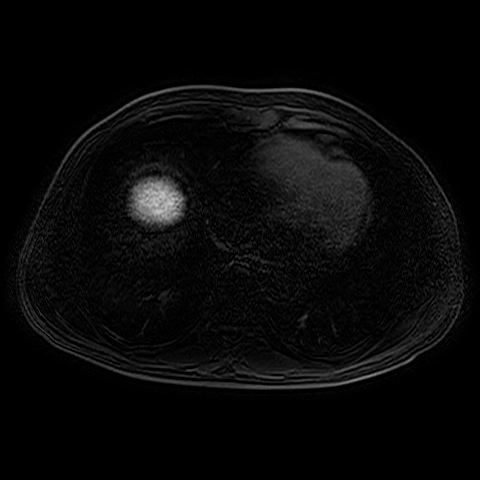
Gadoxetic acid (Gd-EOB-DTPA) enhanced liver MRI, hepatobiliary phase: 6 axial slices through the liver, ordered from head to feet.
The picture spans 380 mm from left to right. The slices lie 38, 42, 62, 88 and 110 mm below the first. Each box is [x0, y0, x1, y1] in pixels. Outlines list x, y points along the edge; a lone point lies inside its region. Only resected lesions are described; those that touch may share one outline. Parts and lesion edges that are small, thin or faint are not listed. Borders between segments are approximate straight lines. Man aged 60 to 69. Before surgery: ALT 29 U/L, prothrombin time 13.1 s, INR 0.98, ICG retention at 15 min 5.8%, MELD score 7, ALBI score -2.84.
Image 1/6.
Cuts segment VIII.
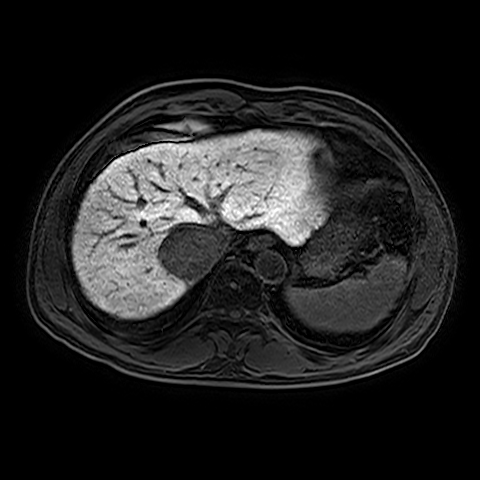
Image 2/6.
Cuts segments II, IV, VII and VIII. Hepatic lesion at [158, 224, 226, 280], lying in segment VII, partly also segment VIII, longest diameter 57 mm here, hypointense to the surrounding liver.
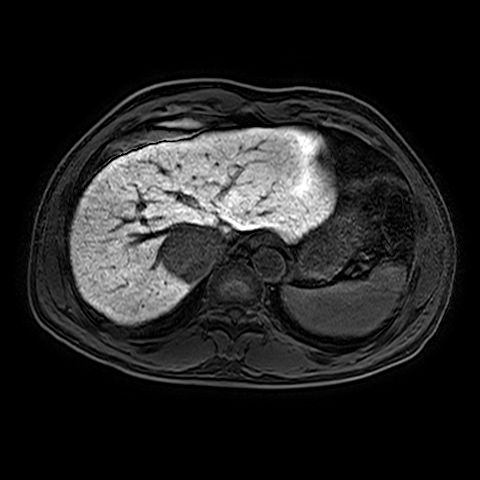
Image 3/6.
Cuts segments II, IV, VII and VIII. Hepatic lesion at [162, 228, 221, 283], in segment VII, 49 mm across on this slice, hypointense to the surrounding liver.
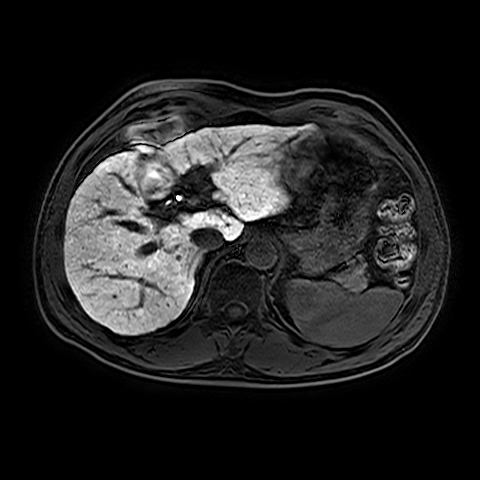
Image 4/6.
Cuts segments I, III, IV, V and VI.
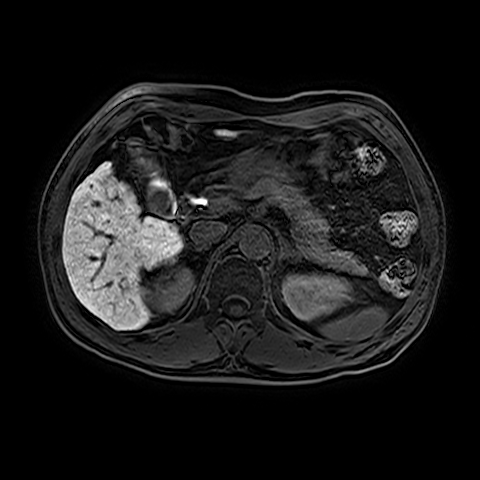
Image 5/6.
Cuts segments V and VI.
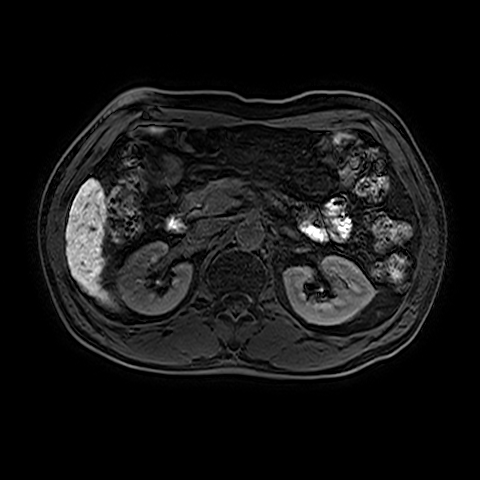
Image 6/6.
Cuts the liver.
Impression: hepatic lesion in segment VII, up to 57 mm across; later resected. Pathology result on record: hepatocellular carcinoma. Non-tumoral liver on pathology: hepatitis.
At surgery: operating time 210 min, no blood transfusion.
No post-hepatectomy liver failure of grade B or C was recorded.